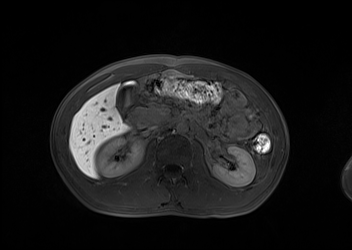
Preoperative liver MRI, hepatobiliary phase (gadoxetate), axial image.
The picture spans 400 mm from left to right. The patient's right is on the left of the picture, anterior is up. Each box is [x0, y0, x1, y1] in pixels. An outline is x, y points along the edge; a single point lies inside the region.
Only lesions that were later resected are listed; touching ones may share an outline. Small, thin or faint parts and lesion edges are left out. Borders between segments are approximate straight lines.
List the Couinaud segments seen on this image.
Segments IV, V and VI.
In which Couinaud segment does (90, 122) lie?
Segment V.